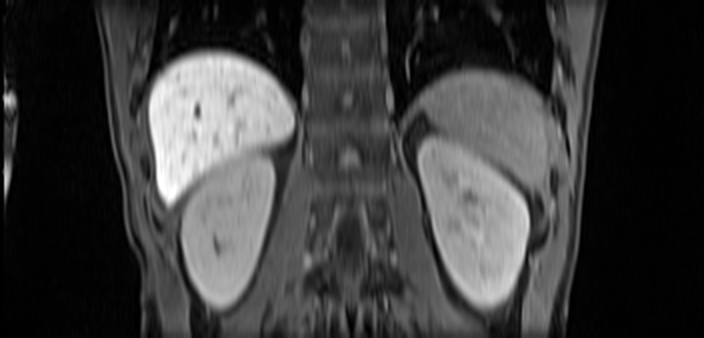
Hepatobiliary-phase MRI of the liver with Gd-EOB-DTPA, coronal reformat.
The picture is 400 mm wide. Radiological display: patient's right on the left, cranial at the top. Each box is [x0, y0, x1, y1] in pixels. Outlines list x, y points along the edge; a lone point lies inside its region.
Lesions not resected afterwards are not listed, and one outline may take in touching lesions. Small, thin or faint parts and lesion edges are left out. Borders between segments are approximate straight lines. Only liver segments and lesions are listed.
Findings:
- Segment VI: outline 149,116 293,116 293,125 282,142 270,142 258,152 245,152 243,157 233,157 230,163 211,168 185,189 174,205 165,205 156,178
- Segment VII: outline 187,53 232,53 235,58 256,63 259,69 271,75 287,96 293,115 150,115 150,96 146,91 154,88 156,80 171,63 176,63
No lesion that was later resected is cut by this slice.